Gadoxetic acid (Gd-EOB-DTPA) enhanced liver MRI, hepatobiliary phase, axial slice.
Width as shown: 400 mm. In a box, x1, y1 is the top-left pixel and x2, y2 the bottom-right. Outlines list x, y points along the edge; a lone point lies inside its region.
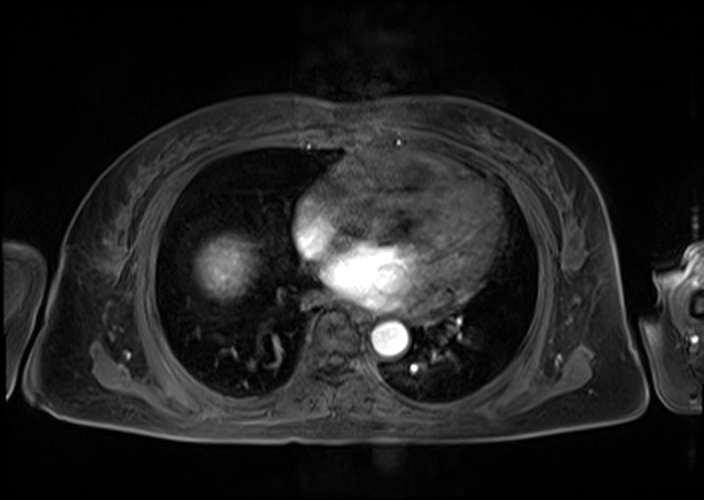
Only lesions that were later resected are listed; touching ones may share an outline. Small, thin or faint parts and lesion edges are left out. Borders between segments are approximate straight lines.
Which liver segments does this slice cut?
Segments 4 and 8.
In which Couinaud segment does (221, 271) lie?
Segment 8.
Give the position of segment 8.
Outline 208,240 245,256 259,266 255,281 247,289 235,293 212,293 202,285 198,277 198,256.